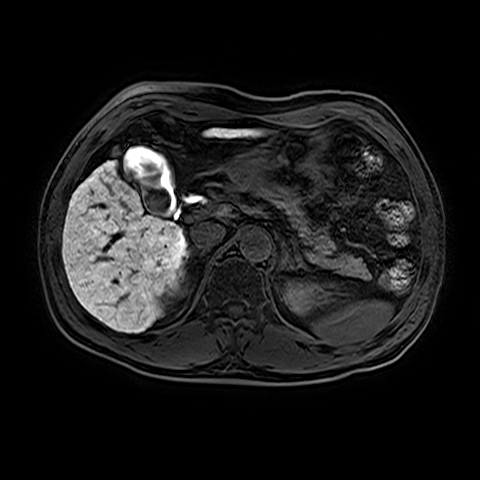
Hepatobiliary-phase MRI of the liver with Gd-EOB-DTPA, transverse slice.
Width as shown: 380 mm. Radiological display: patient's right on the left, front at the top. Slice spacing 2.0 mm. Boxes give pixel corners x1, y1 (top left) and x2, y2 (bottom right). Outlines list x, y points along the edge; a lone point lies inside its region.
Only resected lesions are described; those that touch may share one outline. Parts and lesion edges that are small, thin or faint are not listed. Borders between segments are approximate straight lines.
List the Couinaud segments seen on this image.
Segments III, V and VI.
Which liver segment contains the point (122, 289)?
Segment VI (right posterior section, inferior).
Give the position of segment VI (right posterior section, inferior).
Outline 182,242 183,254 176,287 160,296 160,314 144,329 136,332 114,329 88,311 78,300 70,285 63,260 161,245 165,247 168,244.
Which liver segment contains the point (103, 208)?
Segment V (right anterior section, inferior).